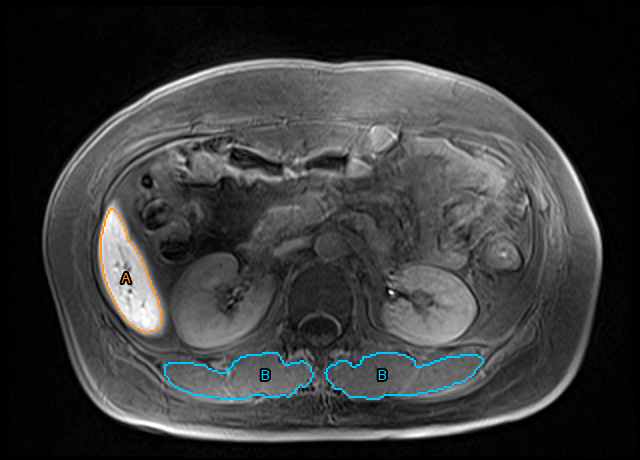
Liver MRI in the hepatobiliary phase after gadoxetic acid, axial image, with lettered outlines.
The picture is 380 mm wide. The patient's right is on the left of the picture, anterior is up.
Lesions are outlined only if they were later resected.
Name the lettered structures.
A: liver
B: paraspinal muscle group (erector spinae)